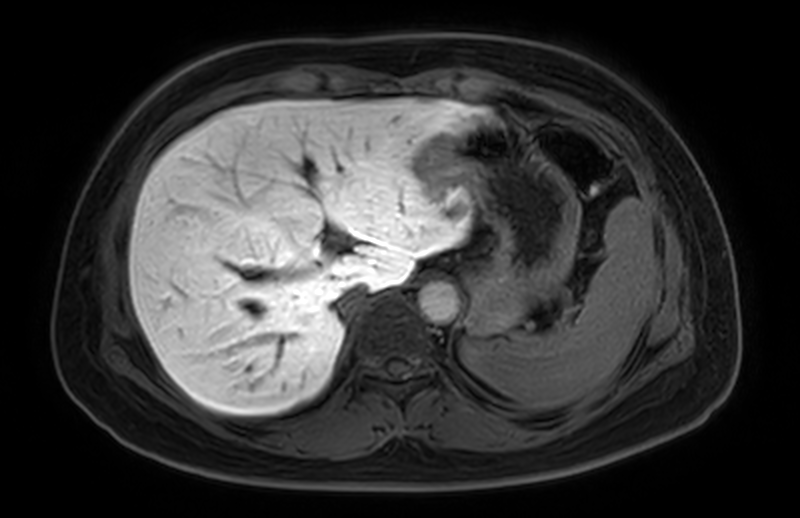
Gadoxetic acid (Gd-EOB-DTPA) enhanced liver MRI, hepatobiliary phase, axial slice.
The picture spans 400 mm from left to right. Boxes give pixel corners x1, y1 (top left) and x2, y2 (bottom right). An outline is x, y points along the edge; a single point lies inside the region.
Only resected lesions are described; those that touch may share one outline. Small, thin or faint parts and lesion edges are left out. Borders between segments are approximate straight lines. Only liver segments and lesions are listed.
Couinaud segment I occupies x1=332 y1=244 x2=415 y2=291. Couinaud segment III: x1=306 y1=98 x2=493 y2=259. Couinaud segment IV is seen at outline 278,100 305,102 309,112 331,214 317,234 317,253 223,199 154,169 182,136 220,112. Couinaud segment VII is seen at x1=142 y1=304 x2=343 y2=413. Couinaud segment VIII is seen at outline 152,170 223,200 313,252 320,266 331,266 339,286 337,297 329,303 246,305 140,321 130,287 130,240 136,206. The lesion is seen at x1=414 y1=132 x2=471 y2=221, lying in Couinaud segment III, 46 mm across on this slice, darker than the surrounding parenchyma.